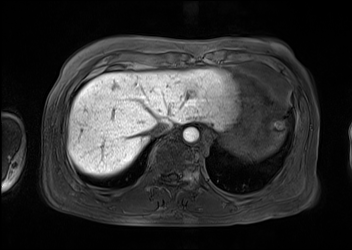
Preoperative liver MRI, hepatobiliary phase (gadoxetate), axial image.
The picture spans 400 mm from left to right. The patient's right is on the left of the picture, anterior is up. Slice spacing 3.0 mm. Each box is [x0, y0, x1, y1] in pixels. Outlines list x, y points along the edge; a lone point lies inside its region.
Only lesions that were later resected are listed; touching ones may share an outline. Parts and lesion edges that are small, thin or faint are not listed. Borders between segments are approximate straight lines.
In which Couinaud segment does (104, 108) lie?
Segment VIII.
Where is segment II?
Outline 199,69 212,69 226,73 234,82 238,99 237,114 234,120 223,129 219,130 215,128 211,122 194,119 181,123 168,117 165,97 165,72 186,72.
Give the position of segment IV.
Outline 119,72 164,72 164,97 167,117 161,118 156,116 111,73.
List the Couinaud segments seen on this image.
Segments II, IV, VII and VIII.
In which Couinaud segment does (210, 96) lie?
Segment II.